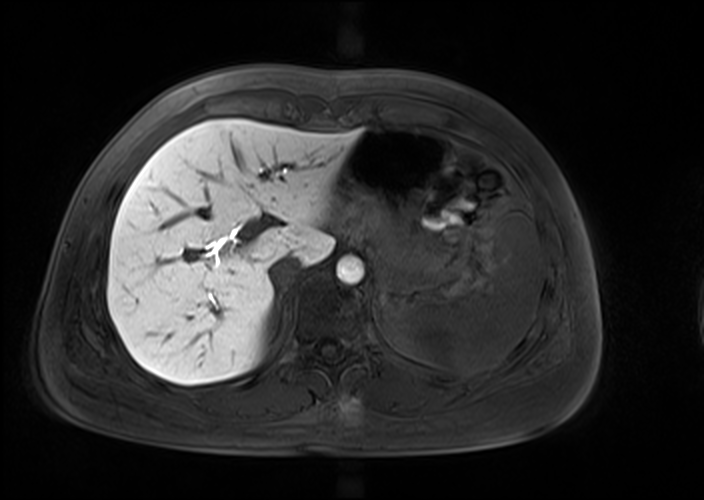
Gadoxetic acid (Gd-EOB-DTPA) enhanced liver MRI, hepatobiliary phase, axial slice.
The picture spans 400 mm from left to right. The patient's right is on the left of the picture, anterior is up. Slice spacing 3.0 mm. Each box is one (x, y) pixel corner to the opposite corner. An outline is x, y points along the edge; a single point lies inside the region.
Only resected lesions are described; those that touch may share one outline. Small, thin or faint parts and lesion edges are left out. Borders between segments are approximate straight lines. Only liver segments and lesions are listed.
Located structures:
- S1: (309, 244)
- S3: (300, 165)
- S4: (225, 160)
- S7: (212, 336)
- S8: (169, 242)